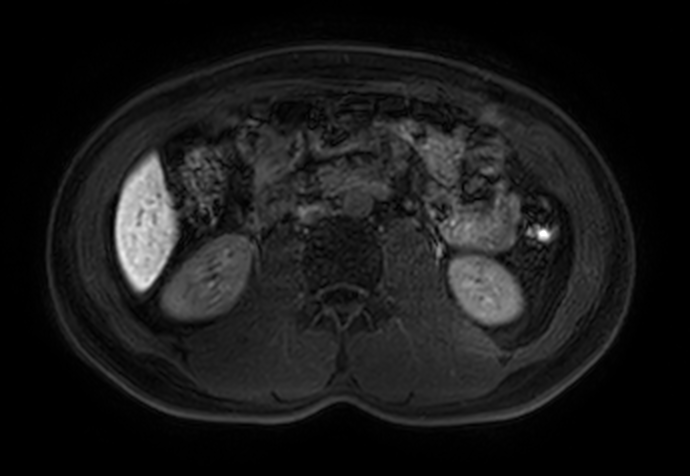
Preoperative liver MRI, hepatobiliary phase (gadoxetate), axial slice.
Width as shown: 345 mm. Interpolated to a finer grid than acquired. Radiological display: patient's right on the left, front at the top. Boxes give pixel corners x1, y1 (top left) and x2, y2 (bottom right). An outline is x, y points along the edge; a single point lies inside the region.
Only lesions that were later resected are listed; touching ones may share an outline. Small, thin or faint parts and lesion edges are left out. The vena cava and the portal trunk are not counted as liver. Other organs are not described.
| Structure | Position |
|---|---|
| liver | outline 150,158 157,160 161,170 173,237 159,273 147,287 138,289 130,281 118,253 116,222 126,182 |
| right back muscle group (paraspinal) | outline 272,326 279,326 280,332 284,326 313,328 335,340 337,357 321,391 305,397 282,397 270,389 265,399 248,401 216,393 196,377 190,365 194,352 233,344 262,330 271,330 |
| left back muscle group (paraspinal) | outline 414,328 427,330 450,350 497,358 495,383 475,397 456,397 437,405 386,401 366,391 352,371 350,344 360,336 383,340 390,330 407,338 |
No resected lesion lies on this slice.